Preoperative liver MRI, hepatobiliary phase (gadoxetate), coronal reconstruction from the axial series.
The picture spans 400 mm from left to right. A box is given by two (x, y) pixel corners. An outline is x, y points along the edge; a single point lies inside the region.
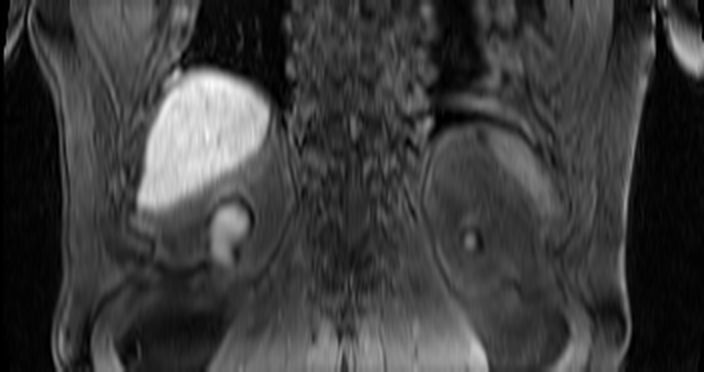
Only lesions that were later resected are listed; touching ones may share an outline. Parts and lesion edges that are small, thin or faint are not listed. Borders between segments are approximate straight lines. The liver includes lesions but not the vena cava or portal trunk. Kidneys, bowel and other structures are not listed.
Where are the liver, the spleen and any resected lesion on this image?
The liver occupies outline (195, 70) (224, 70) (235, 81) (244, 81) (261, 94) (271, 120) (248, 162) (221, 173) (218, 179) (209, 179) (198, 191) (189, 191) (172, 208) (153, 214) (150, 208) (136, 207) (138, 181) (144, 178) (146, 135) (152, 132) (150, 123) (160, 120) (156, 111) (164, 108) (170, 88) (178, 87). The spleen is seen at outline (490, 140) (517, 140) (521, 149) (527, 152) (529, 161) (535, 164) (539, 184) (547, 187) (547, 190) (543, 193) (544, 202) (537, 202) (534, 197) (531, 197) (530, 193) (524, 190) (516, 175) (509, 173) (504, 164) (498, 161).
No lesion that was later resected is cut by this slice.